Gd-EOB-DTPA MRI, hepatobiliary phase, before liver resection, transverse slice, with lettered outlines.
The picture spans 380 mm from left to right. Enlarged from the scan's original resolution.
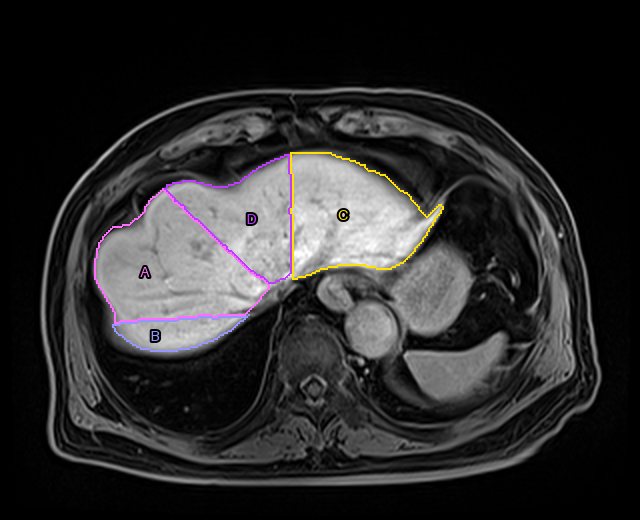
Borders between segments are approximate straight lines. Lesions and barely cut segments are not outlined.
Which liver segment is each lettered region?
A: segment VIII
B: segment VII
C: segment II
D: segment IV